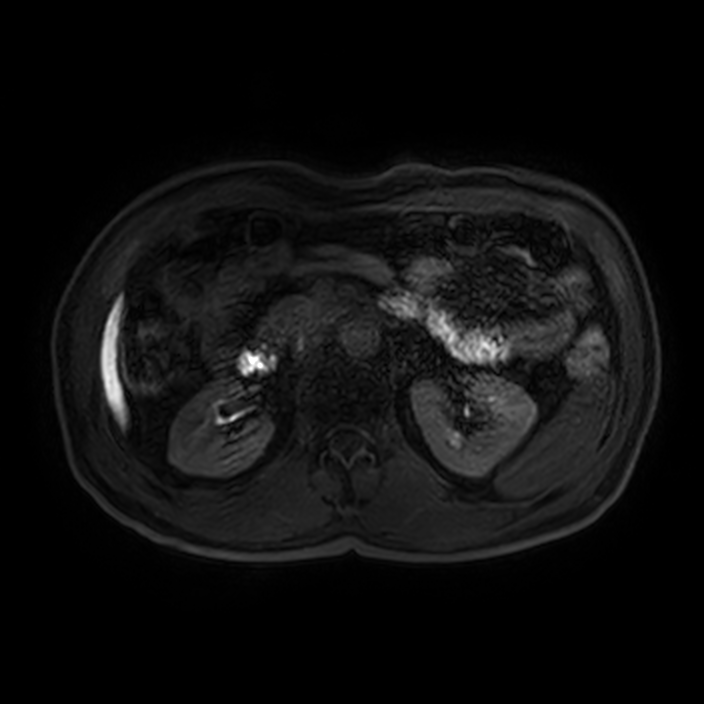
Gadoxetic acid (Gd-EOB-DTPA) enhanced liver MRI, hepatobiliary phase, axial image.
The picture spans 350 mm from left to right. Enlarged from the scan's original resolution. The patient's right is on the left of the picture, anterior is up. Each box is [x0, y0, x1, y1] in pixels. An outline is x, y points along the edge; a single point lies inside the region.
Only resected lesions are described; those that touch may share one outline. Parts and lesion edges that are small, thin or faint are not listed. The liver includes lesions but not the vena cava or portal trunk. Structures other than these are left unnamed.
The liver lies at outline 114,308 117,308 115,377 117,378 117,385 121,392 121,401 123,402 123,419 120,419 116,415 108,399 108,394 106,393 106,380 104,379 104,370 102,369 104,334 106,333 106,326 108,325 110,314. The spleen lies at outline 580,394 587,394 599,406 599,435 595,436 595,443 567,473 545,489 527,495 508,495 500,487 500,478. The right paraspinal muscle group is seen at outline 304,460 309,462 310,474 327,472 339,484 335,497 329,493 325,496 333,506 327,523 285,537 262,539 224,533 198,519 196,510 200,506 251,498. The left paraspinal muscle group is seen at [358, 462, 505, 543].
No resected lesion lies on this slice.